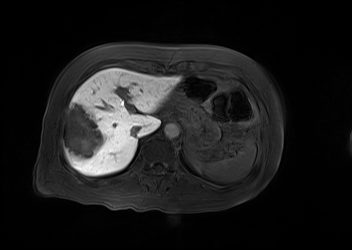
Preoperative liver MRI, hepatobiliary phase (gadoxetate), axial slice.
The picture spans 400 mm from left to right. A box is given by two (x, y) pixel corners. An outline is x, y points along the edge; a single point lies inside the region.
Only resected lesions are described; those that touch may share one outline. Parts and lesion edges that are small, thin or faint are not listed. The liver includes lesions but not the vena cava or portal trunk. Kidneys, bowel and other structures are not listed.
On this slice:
- Liver: outline (113, 67) (155, 77) (180, 77) (180, 80) (152, 112) (143, 112) (136, 107) (131, 101) (128, 88) (117, 90) (121, 104) (128, 113) (150, 115) (159, 119) (160, 123) (152, 132) (136, 137) (133, 155) (126, 165) (113, 172) (92, 175) (76, 168) (65, 155) (61, 140) (62, 119) (73, 96) (86, 80)
- Spleen: outline (252, 145) (253, 146) (252, 160) (244, 172) (240, 174) (238, 177) (233, 178) (232, 180) (223, 180) (222, 178) (211, 176) (203, 169) (204, 163) (218, 162) (228, 158) (238, 158) (245, 149)
- Hepatic lesion: outline (75, 105) (80, 105) (84, 108) (91, 119) (98, 125) (98, 129) (104, 138) (103, 143) (89, 158) (71, 153) (69, 149) (66, 147) (63, 138) (64, 127) (68, 120) (68, 109); 63 mm across on this slice; darker than the surrounding parenchyma